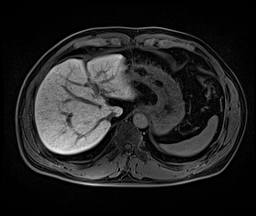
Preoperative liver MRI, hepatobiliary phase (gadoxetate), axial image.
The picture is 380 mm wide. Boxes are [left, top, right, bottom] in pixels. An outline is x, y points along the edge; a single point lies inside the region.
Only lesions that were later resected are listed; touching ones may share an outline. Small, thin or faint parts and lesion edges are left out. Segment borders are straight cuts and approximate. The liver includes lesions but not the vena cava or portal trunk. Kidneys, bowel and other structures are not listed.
{"liver": "[35, 55, 133, 153]", "spleen": "outline 215,115 216,116 215,130 208,142 197,152 191,154 178,154 169,152 160,146 163,143 179,143 199,135 208,125 209,120"}
This slice passes through no resected lesion.